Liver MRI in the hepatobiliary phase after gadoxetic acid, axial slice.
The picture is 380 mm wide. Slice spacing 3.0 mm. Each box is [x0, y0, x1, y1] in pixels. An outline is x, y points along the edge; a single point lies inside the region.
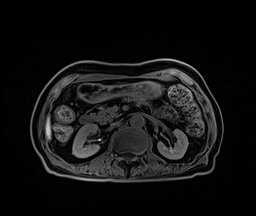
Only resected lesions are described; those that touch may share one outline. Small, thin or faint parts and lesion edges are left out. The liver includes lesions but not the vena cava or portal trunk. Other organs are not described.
The liver is seen at outline 48,119 48,121 49,122 49,136 47,135 47,133 46,132 46,126 47,125 47,121 48,120. The right paraspinal musculature is seen at outline 105,156 108,156 111,161 115,161 116,164 123,169 123,175 98,175 94,173 84,173 79,171 79,166 88,166 90,164 102,159. The left paraspinal musculature is seen at outline 154,161 156,161 158,164 161,164 163,166 177,165 178,168 173,172 160,175 142,175 141,173 133,174 133,170 137,167.
No resected lesion lies on this slice.